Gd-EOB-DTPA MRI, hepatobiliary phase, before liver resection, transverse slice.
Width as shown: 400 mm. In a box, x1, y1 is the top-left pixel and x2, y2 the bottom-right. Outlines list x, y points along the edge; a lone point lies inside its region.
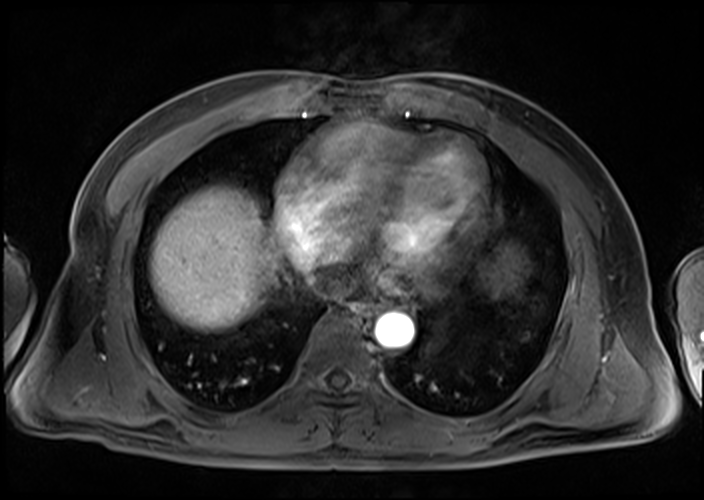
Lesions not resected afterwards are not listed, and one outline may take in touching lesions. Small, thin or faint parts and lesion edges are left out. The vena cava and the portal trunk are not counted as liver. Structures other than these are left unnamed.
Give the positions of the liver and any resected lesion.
The liver lies at x1=152 y1=188 x2=271 y2=327.
No lesion that was later resected is cut by this slice.